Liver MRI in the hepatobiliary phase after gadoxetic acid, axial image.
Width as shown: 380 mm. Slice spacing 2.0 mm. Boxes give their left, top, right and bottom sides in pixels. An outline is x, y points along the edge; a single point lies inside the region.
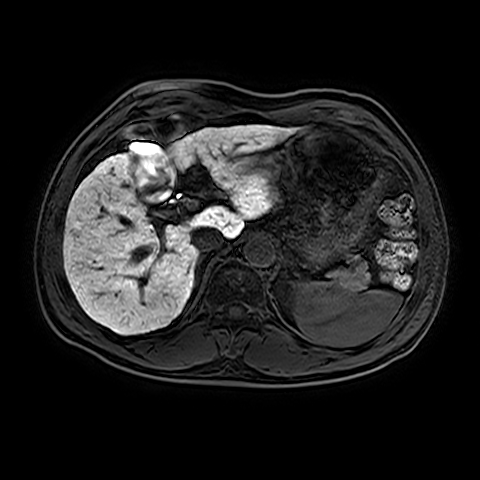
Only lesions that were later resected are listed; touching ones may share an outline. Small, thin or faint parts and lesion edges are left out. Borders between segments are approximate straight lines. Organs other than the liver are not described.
Segment I: outline (213, 206) (226, 207) (241, 216) (243, 226) (237, 235) (227, 237) (214, 227) (193, 226) (191, 224) (196, 215). Segment III is seen at outline (252, 124) (294, 130) (269, 146) (230, 157) (237, 160) (247, 158) (252, 171) (265, 175) (274, 195) (264, 212) (243, 218) (229, 191) (215, 179) (211, 169) (195, 152) (191, 135) (208, 127). Segment IV lies at outline (188, 136) (191, 137) (195, 154) (192, 161) (182, 169) (177, 166) (170, 151) (175, 143). Segment V: outline (116, 155) (125, 155) (128, 159) (134, 196) (142, 206) (145, 220) (157, 241) (64, 256) (66, 217) (76, 190) (100, 163) and outline (169, 226) (189, 226) (188, 236) (167, 240) (166, 229). Segment VI lies at outline (187, 237) (187, 243) (197, 251) (189, 294) (181, 310) (161, 327) (139, 333) (122, 334) (98, 322) (83, 309) (66, 275) (64, 267) (66, 256) (155, 242) (158, 242) (155, 250) (162, 255) (169, 249) (168, 240).
No lesion that was later resected is cut by this slice.